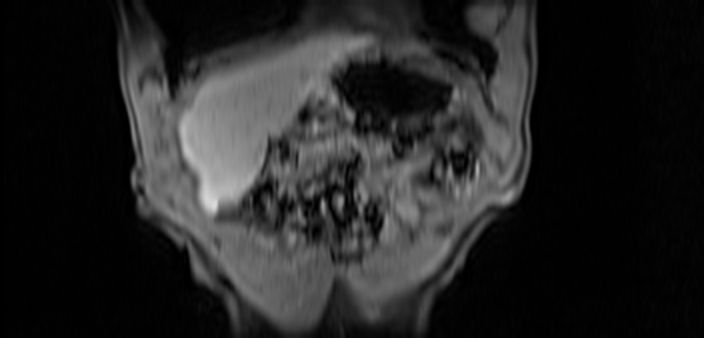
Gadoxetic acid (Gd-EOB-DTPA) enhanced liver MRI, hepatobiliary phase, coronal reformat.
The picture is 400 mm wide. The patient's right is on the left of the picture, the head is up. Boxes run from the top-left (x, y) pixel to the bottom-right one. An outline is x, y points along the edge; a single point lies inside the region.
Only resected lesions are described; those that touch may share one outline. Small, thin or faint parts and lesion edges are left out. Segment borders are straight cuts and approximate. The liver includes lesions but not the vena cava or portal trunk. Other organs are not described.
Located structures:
- Liver: outline 323,32 368,37 369,46 337,62 287,125 267,133 263,157 247,188 241,194 231,194 228,200 217,200 212,215 204,209 202,180 186,157 180,135 182,117 200,85 221,69 236,69 239,63 286,53 307,37 320,37
No lesion that was later resected is cut by this slice.